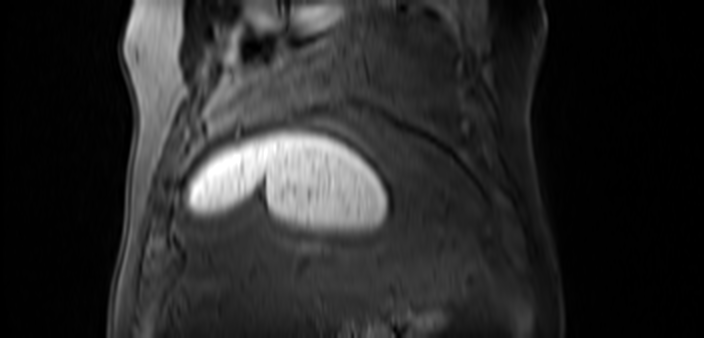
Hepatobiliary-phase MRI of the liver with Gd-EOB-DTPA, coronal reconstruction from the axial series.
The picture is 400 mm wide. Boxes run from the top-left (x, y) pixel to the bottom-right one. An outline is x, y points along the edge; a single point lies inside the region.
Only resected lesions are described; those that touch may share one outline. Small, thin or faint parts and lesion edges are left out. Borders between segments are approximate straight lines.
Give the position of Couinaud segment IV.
Outline 269,132 293,135 279,143 277,157 269,159 257,188 251,189 240,205 231,207 230,216 193,216 186,196 196,170 204,167 204,159 230,143 250,143 253,137 266,137.
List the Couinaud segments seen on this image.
Couinaud segments II, III and IV.
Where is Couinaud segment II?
Outline 294,132 324,132 333,143 339,143 341,148 348,148 362,158 367,168 268,168 270,159 278,157 280,143 292,137.
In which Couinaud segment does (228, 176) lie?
Couinaud segment IV.